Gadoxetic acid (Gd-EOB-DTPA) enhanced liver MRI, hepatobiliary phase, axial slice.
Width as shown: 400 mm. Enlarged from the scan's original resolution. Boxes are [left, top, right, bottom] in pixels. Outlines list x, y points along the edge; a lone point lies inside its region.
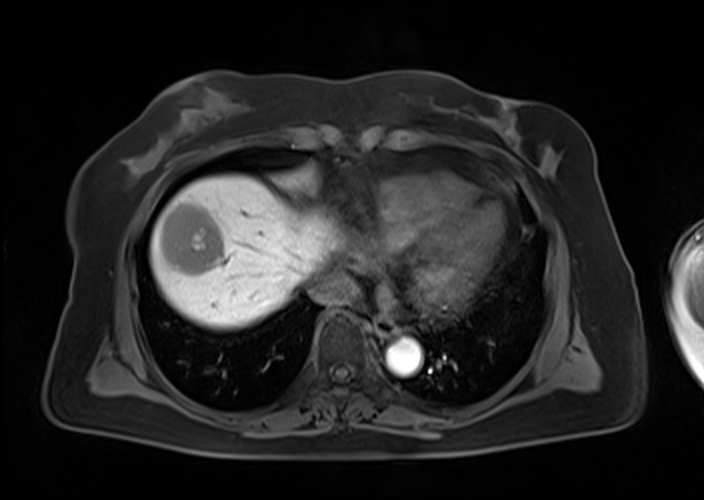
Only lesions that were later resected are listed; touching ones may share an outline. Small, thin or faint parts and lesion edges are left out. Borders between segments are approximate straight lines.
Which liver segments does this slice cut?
Segments II, IV, VII and VIII.
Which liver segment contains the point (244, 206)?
Segment IV.
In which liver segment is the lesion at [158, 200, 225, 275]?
Segment VIII.
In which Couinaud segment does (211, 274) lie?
Segment VIII.
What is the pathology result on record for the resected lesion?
Hepatocellular carcinoma.